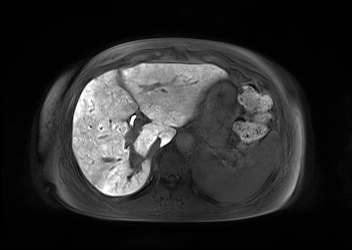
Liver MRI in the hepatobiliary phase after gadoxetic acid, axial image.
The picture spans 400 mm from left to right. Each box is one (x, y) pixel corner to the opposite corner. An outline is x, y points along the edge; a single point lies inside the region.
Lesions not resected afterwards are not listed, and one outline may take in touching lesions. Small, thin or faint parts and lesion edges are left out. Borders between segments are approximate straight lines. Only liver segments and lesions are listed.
{"Couinaud segment I": "(164, 131)", "Couinaud segment III": "(168, 93)", "Couinaud segment IV": "(108, 90)", "Couinaud segment V": "(96, 133)", "Couinaud segment VI": "(119, 176)"}